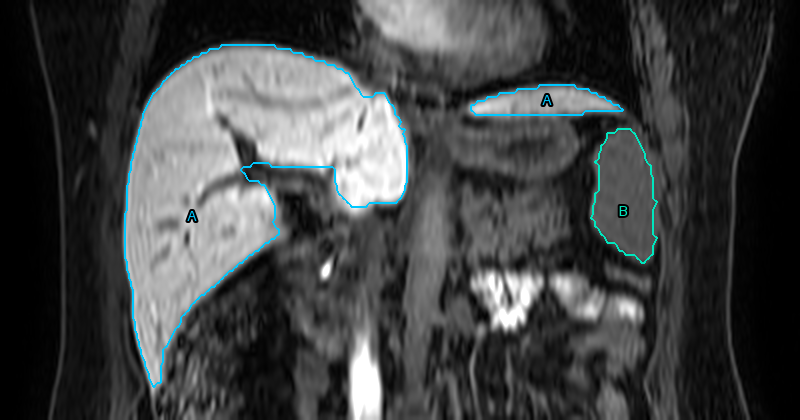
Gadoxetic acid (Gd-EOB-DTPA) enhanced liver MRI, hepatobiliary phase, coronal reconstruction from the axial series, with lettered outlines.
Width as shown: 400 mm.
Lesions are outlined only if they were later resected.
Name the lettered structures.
A: liver
B: spleen